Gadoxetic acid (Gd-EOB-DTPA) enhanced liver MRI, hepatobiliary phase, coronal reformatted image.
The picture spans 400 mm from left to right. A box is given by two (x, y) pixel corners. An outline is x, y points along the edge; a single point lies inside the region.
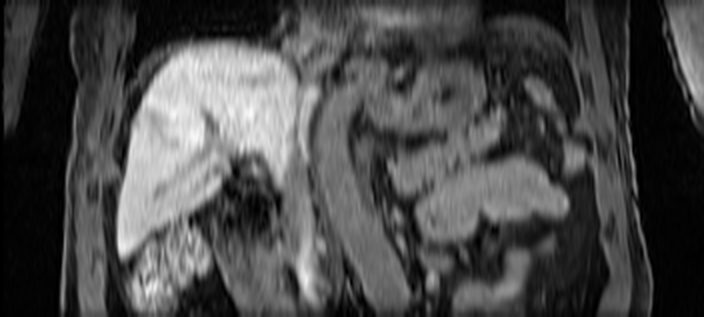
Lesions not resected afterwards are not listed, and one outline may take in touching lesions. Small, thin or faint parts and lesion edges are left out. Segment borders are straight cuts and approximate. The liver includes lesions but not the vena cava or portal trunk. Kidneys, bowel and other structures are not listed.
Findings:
- Liver: outline (187, 42) (242, 42) (245, 48) (274, 53) (293, 75) (296, 100) (306, 85) (315, 85) (319, 93) (307, 122) (307, 151) (305, 157) (295, 152) (289, 167) (277, 173) (264, 152) (238, 142) (213, 142) (225, 165) (213, 194) (155, 226) (122, 257) (118, 202) (132, 128) (152, 80)